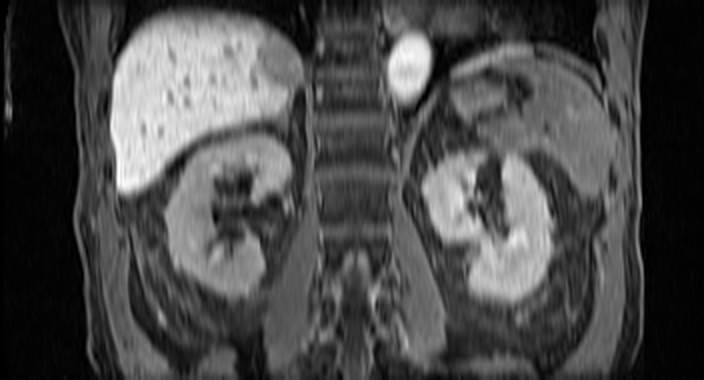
Liver MRI in the hepatobiliary phase after gadoxetic acid, coronal reconstruction from the axial series.
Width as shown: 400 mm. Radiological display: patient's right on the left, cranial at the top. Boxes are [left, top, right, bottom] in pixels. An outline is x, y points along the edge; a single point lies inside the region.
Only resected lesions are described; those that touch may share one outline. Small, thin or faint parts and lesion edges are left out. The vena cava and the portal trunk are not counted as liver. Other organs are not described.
Located structures:
- Liver: box [110, 5, 303, 194] and point (473, 63)
- Spleen: outline 509,58 562,63 591,91 603,128 603,167 595,180 594,194 581,194 564,164 544,147 505,147 494,136 482,135 483,121 524,125 524,106 530,104 532,85 526,73 502,67
- Hepatic lesion: [256, 32, 303, 83]; 37 mm across on this slice; darker than the surrounding parenchyma